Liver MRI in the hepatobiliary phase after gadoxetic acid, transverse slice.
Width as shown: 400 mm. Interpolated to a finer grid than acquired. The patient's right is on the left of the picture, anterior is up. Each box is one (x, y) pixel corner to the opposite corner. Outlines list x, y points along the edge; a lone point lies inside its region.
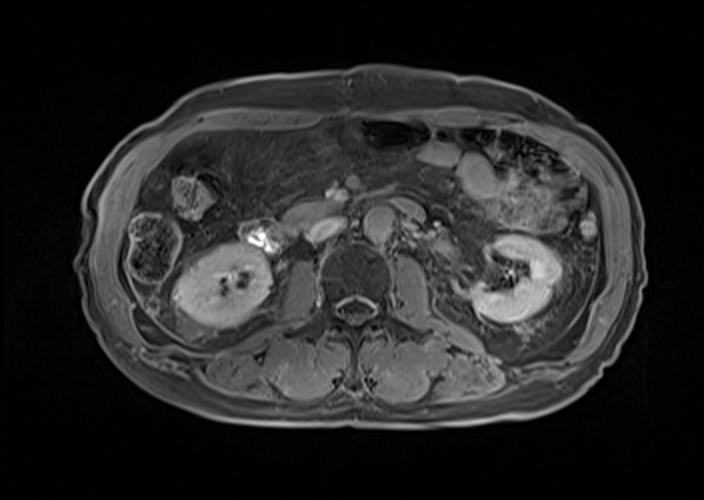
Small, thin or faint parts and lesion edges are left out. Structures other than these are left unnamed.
Located structures:
- Right paraspinal musculature: (208, 342) to (349, 399)
- Left paraspinal musculature: (362, 342) to (503, 403)